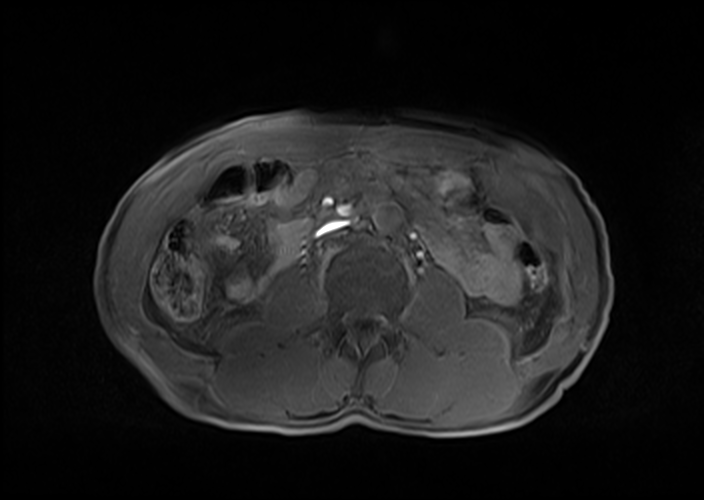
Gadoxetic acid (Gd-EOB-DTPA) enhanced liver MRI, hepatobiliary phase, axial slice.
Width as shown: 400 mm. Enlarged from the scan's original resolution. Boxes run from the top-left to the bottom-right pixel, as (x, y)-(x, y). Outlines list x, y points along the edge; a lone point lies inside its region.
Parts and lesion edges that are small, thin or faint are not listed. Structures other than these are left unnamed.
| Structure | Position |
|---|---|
| right paraspinal muscle group | (216, 346)-(351, 415) |
| left paraspinal muscle group | (364, 344)-(509, 423) |